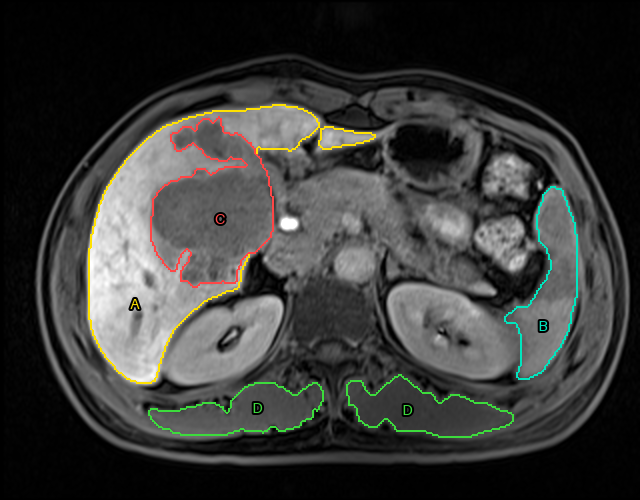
Gd-EOB-DTPA MRI, hepatobiliary phase, before liver resection, transverse slice, with lettered outlines.
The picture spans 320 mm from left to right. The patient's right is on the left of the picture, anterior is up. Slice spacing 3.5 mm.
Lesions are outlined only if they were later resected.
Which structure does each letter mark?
A: liver
B: spleen
C: lesion (later resected)
D: paraspinal musculature